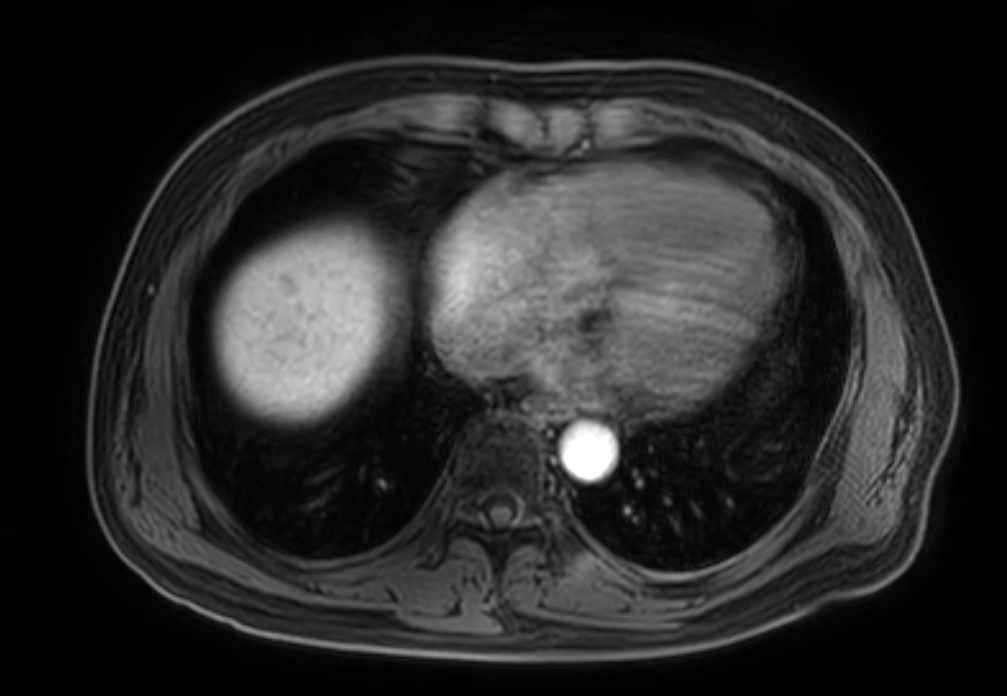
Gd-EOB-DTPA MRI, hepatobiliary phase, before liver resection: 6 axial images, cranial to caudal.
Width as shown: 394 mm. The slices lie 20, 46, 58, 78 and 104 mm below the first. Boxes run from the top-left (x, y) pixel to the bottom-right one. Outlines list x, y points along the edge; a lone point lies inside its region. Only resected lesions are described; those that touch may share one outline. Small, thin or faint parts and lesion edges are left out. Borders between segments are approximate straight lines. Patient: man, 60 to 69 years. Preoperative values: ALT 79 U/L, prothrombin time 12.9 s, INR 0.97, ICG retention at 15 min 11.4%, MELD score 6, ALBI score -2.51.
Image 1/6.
Shows segments IV and VIII.
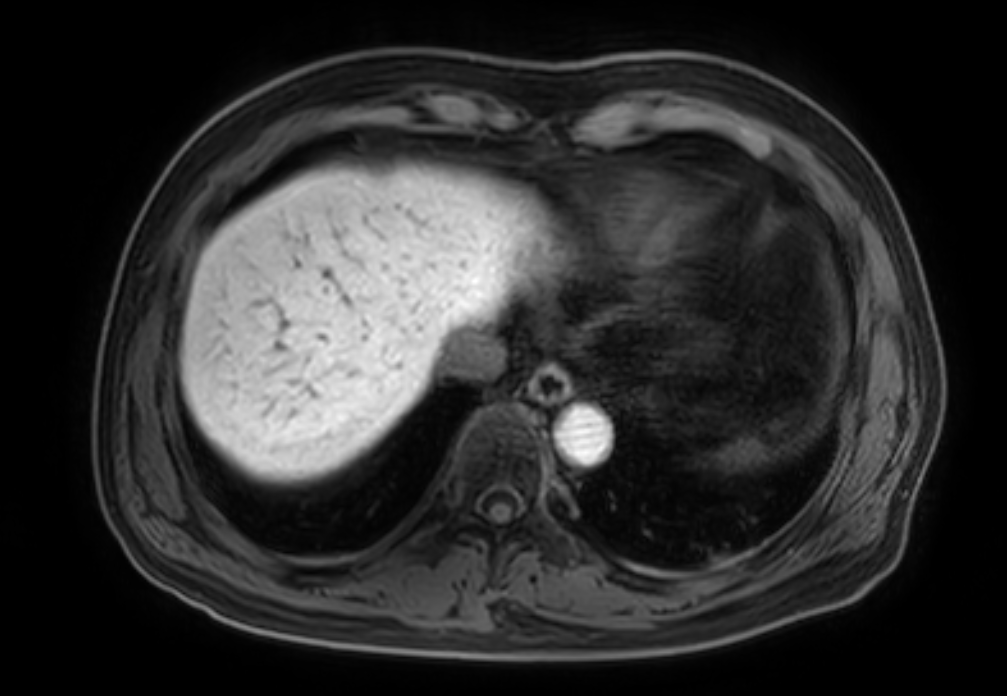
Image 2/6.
Shows segments II, IV, VII and VIII.
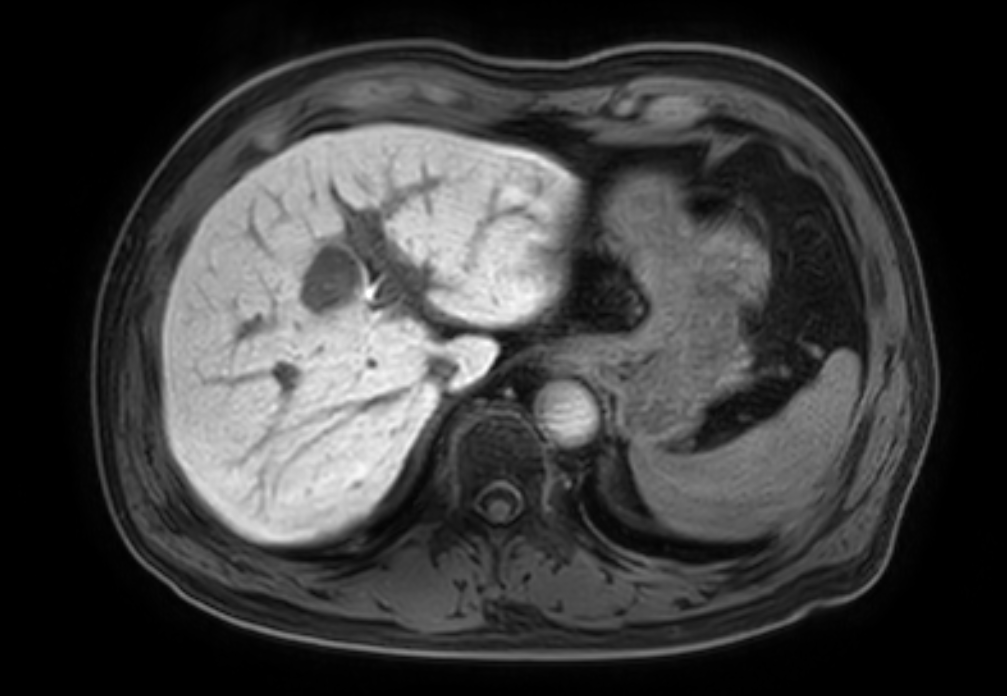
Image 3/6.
Shows segments I, III, IV, VII and VIII. Liver lesion at (301, 242) to (362, 313), in segment IV, measuring 30 mm on this slice, darker than the surrounding parenchyma.
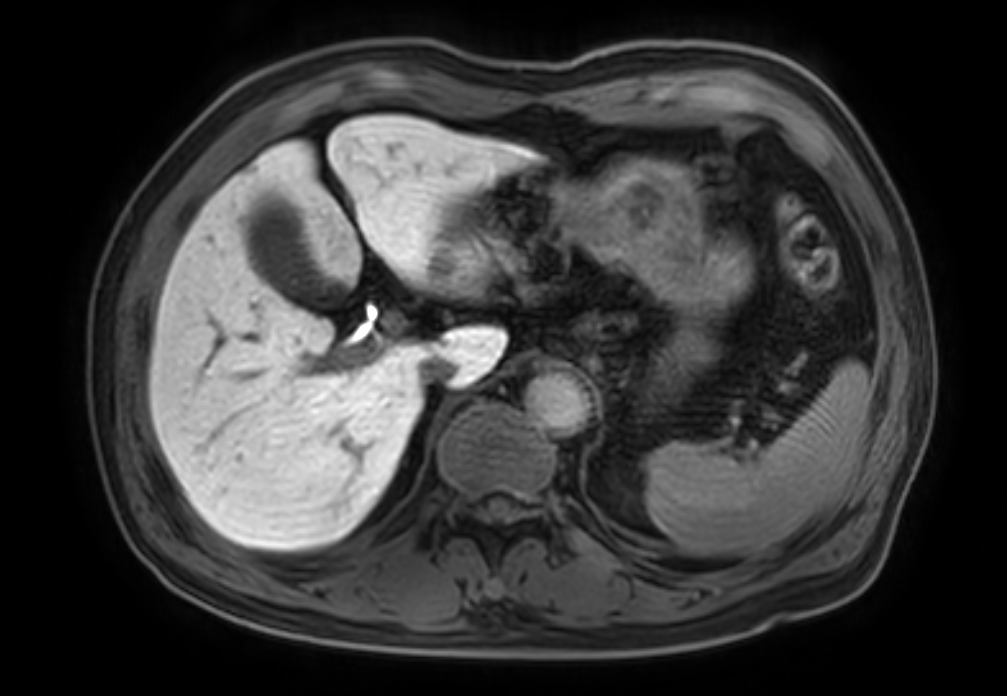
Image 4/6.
Shows segments I, III, IV, V and VI.
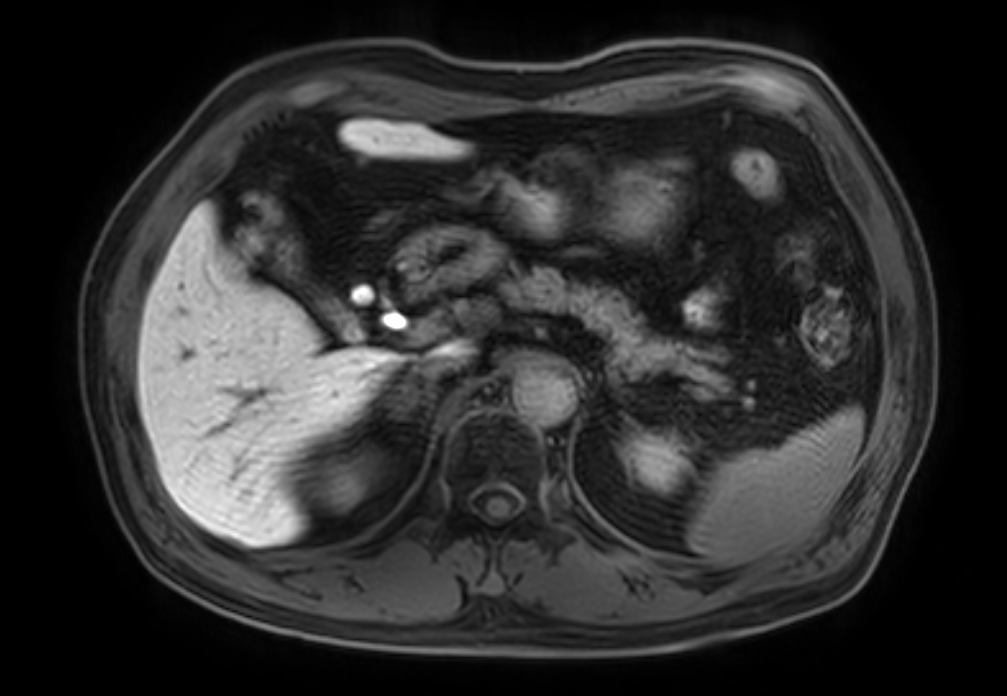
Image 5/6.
Shows segments I, III, IV, V and VI.
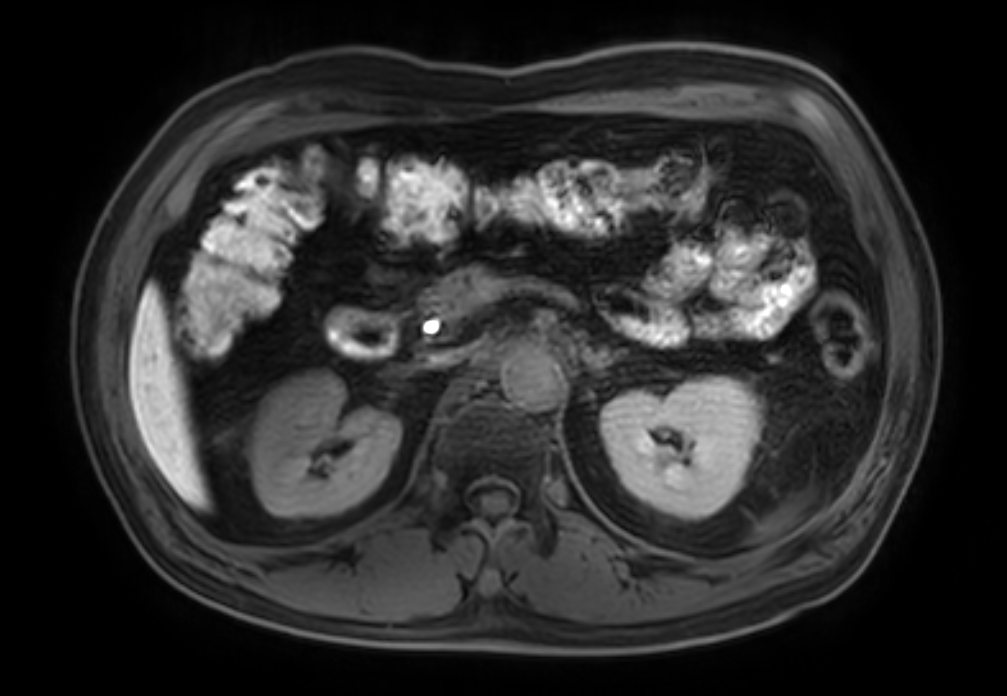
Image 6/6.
Shows the liver.
Overall: liver lesion in segment IV, up to 30 mm across; later resected. Histology of the resected specimen: hepatocellular carcinoma with intrahepatic cholangiocarcinoma. Non-tumoral liver on pathology: fibrosis or cirrhosis.
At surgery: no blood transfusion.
No post-hepatectomy liver failure of grade B or C was recorded.